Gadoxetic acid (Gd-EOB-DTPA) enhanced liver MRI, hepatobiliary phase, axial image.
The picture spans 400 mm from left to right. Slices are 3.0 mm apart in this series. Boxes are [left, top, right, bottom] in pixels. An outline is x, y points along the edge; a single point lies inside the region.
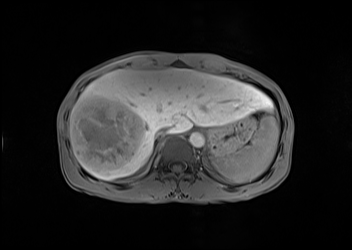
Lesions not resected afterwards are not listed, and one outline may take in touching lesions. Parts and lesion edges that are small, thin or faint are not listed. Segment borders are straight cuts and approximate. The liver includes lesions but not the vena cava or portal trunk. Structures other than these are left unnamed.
{"liver": "outline 163,67 196,69 248,83 268,96 274,107 271,110 251,111 223,125 202,127 192,121 191,128 183,133 165,134 169,126 160,127 155,131 151,151 132,173 109,179 94,175 80,163 70,142 70,118 76,100 89,84 112,71 145,71", "spleen": "outline 266,117 272,118 274,138 268,160 262,166 259,172 253,174 252,176 242,178 241,180 221,173 213,165 213,158 231,157 238,151 252,146 256,141 261,122", "liver lesion": "outline 95,95 119,99 135,112 143,122 143,132 137,150 126,160 116,165 113,173 102,172 101,167 89,164 78,155 71,143 76,108 82,99; located in segment VII; measuring 92 mm on this slice; darker than the surrounding parenchyma"}